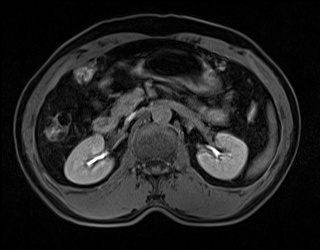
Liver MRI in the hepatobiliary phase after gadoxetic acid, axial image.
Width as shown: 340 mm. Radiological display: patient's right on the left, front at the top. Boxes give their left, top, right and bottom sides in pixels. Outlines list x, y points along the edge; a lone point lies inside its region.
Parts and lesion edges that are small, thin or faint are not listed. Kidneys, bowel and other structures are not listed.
{"spleen": "outline (269, 107) (273, 108) (275, 116) (275, 146) (269, 160) (264, 166) (253, 174) (247, 175) (252, 169) (255, 161) (264, 153) (268, 146) (271, 133)", "right paraspinal musculature": "left=67, top=178, right=151, bottom=218", "left paraspinal musculature": "left=161, top=176, right=240, bottom=217"}